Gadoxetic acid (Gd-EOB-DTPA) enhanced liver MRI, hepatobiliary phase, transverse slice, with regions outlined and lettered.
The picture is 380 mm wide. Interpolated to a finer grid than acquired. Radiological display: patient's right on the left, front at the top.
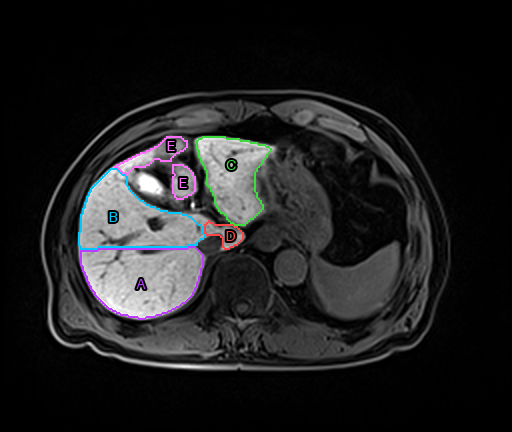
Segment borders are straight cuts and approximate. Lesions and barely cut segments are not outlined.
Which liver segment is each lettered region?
A: Couinaud segment VII
B: Couinaud segment VIII
C: Couinaud segment III
D: Couinaud segment I
E: Couinaud segment IV